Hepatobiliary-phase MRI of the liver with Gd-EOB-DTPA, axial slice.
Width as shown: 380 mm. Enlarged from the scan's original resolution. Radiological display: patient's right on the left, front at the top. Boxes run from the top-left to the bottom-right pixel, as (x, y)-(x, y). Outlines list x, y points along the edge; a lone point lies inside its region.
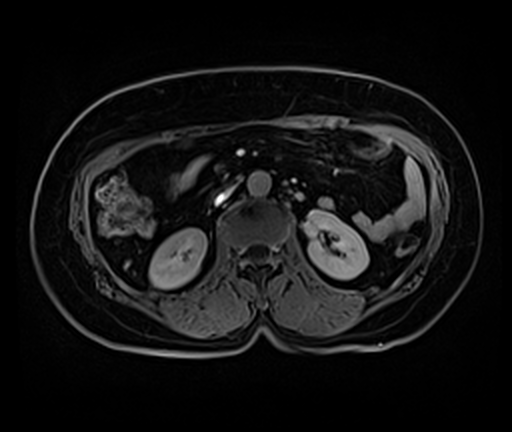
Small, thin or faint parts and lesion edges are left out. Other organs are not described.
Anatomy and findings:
- Right back muscle group (paraspinal): (160, 272)-(255, 337)
- Left back muscle group (paraspinal): (266, 274)-(363, 333)